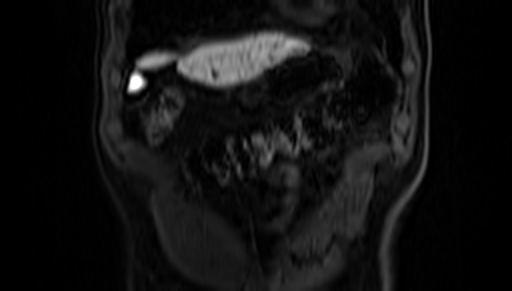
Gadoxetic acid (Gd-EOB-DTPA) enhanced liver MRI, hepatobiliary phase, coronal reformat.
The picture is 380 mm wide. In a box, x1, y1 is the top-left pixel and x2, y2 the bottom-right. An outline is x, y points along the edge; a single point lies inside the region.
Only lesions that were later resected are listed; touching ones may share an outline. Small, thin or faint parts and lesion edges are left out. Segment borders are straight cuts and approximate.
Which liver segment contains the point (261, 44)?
Segment II.
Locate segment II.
x1=190 y1=32 x2=307 y2=56.
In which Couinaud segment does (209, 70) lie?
Segment III.
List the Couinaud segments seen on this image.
Segments II, III and IV.